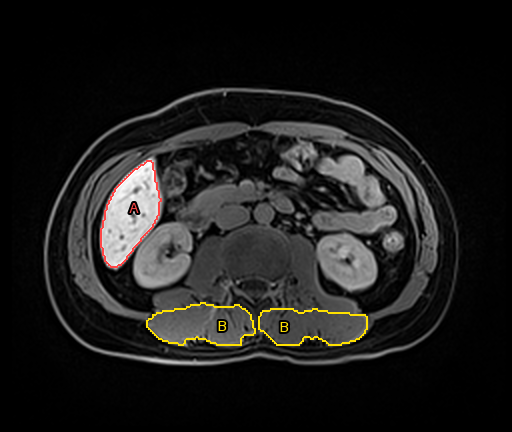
Preoperative liver MRI, hepatobiliary phase (gadoxetate), transverse slice, with lettered outlines.
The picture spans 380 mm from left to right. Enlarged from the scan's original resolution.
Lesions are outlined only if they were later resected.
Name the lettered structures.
A: liver
B: paraspinal muscle group